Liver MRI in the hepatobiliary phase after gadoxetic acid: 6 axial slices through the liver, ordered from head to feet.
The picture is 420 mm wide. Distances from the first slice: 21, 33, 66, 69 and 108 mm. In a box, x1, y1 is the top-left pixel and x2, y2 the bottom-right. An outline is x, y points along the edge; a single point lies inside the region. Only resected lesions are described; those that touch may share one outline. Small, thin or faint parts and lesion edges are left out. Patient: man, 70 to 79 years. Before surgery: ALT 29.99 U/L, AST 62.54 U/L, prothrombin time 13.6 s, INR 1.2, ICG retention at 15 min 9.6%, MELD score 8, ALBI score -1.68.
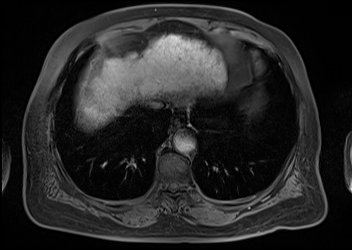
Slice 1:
Cuts the liver.
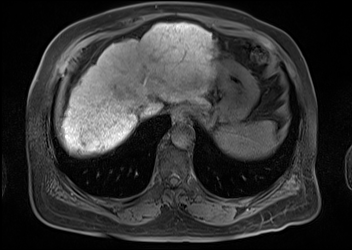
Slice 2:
Cuts the liver. Focal liver lesion at x1=79 y1=131 x2=99 y2=151, measuring 26 mm on this slice.
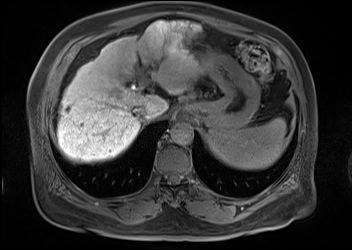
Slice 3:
Cuts the liver.
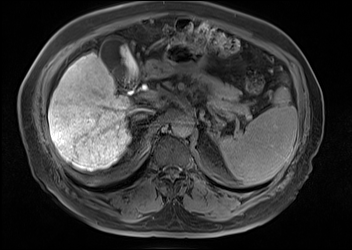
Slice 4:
Cuts the liver.
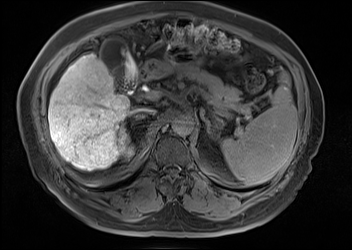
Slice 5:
Cuts the liver.
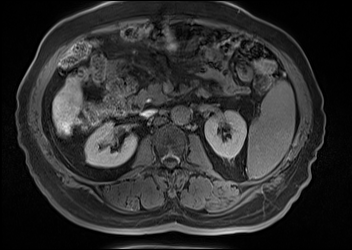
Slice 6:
Cuts the liver.
Overall: focal liver lesion, up to 26 mm across; later resected. Pathology after resection: hepatocellular carcinoma. Pathology of the surrounding liver: fibrosis or cirrhosis.
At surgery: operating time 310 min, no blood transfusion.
Post-hepatectomy liver failure of grade B or C was recorded.